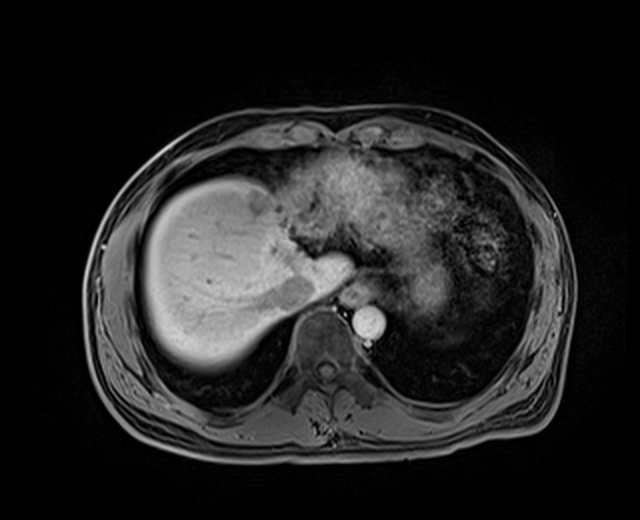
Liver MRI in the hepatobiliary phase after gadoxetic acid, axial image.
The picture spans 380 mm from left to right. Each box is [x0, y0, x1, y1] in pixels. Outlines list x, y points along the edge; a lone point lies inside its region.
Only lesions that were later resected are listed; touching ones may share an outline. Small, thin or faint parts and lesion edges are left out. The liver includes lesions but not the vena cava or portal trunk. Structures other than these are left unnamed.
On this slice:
- Liver: outline 216,176 245,176 261,184 271,196 287,239 293,240 310,262 326,254 345,254 353,262 353,273 321,299 314,299 314,284 301,271 292,271 269,294 283,308 283,315 264,329 243,355 223,367 194,367 176,359 154,333 144,293 144,240 152,220 170,198 190,184
- Liver lesion: outline 252,188 263,190 265,195 271,200 271,209 267,213 264,213 263,215 254,215 248,209 246,196; 18 mm across on this slice; hypointense relative to the liver